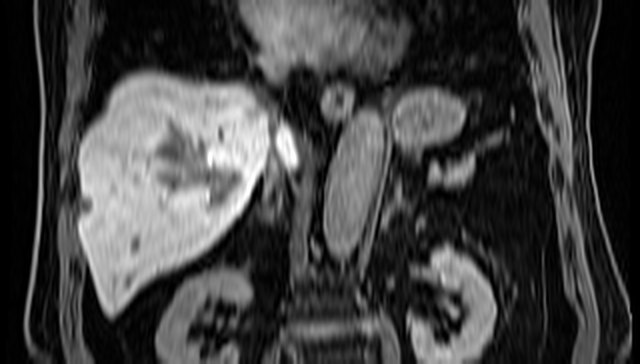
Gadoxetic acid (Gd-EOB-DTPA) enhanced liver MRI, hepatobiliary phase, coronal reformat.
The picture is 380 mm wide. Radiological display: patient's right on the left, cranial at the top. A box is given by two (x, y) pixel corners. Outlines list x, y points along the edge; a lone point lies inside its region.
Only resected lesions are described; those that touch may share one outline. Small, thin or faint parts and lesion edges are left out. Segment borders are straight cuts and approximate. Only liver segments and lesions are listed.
Segment 1 is seen at outline (279, 121) (286, 121) (288, 126) (292, 126) (293, 135) (297, 137) (293, 145) (297, 152) (303, 153) (299, 158) (301, 165) (298, 171) (289, 171) (276, 155) (276, 137) (274, 132). Segment 5 lies at outline (80, 167) (257, 167) (259, 180) (249, 188) (243, 210) (214, 247) (194, 262) (173, 267) (164, 277) (147, 282) (121, 309) (119, 317) (106, 317) (80, 241). Segment 8: outline (137, 71) (164, 71) (167, 76) (178, 76) (181, 81) (206, 81) (209, 86) (242, 86) (249, 96) (255, 97) (261, 111) (269, 112) (267, 160) (262, 166) (79, 166) (80, 142) (90, 122) (104, 114) (118, 82) (126, 81). The lesion lies at (152, 121)-(215, 191), located in segment 8, extending into segment 5, longest diameter 43 mm here, darker than the surrounding parenchyma.